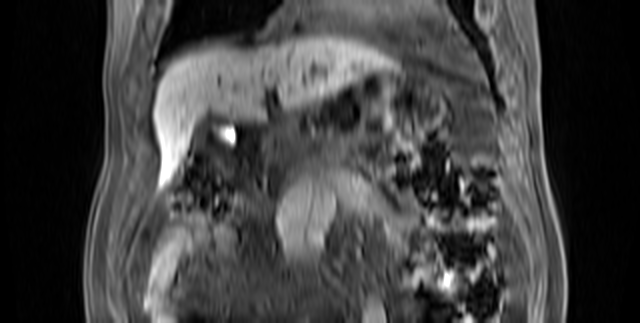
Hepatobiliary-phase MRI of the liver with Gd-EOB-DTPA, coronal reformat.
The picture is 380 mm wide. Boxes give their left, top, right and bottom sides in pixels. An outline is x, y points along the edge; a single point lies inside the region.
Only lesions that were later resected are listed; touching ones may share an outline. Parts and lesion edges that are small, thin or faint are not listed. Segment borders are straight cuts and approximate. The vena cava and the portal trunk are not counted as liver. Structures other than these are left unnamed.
On this slice:
- Liver: outline (303, 35) (354, 35) (399, 61) (403, 74) (374, 70) (361, 75) (336, 95) (323, 95) (318, 110) (285, 110) (276, 85) (261, 102) (264, 120) (233, 120) (209, 110) (193, 122) (185, 155) (163, 181) (154, 107) (172, 61) (211, 45) (259, 50)